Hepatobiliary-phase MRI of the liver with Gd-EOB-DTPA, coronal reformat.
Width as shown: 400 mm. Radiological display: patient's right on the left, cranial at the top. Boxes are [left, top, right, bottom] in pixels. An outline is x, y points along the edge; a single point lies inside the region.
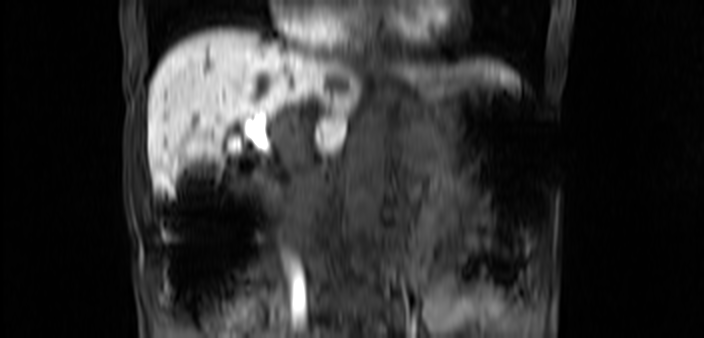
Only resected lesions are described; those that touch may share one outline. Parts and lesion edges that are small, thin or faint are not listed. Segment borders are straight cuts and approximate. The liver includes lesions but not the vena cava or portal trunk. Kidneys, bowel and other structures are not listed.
{"liver": "outline 209,26 244,26 293,58 344,63 348,73 327,77 358,79 363,88 353,101 339,151 319,152 314,146 320,110 281,110 265,117 272,126 229,126 221,143 223,167 193,163 177,175 177,194 154,194 146,85 170,48"}